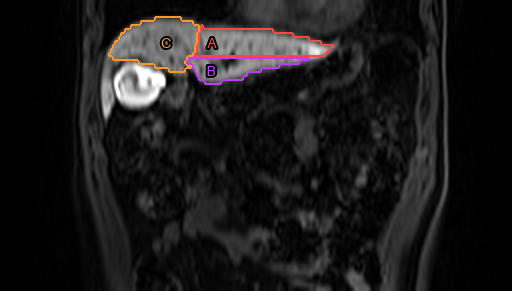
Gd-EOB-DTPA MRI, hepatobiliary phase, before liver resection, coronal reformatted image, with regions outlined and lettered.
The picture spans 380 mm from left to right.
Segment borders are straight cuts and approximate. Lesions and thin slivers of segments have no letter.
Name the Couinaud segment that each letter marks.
A: segment II
B: segment III
C: segment IV